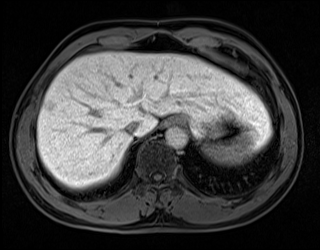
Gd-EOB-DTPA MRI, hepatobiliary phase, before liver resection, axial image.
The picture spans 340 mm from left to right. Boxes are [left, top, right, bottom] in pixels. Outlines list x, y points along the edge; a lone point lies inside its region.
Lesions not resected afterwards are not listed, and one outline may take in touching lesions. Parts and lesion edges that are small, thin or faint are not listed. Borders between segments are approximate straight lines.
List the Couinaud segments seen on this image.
Segments I, II, IV, VII and VIII.
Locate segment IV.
Outline 102,52 133,52 146,54 143,110 138,110 134,113 132,112 65,68 76,58.
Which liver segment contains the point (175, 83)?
Segment II.
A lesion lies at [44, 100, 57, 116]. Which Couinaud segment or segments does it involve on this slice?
Segment VIII.
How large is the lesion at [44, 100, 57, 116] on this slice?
About 19 mm.